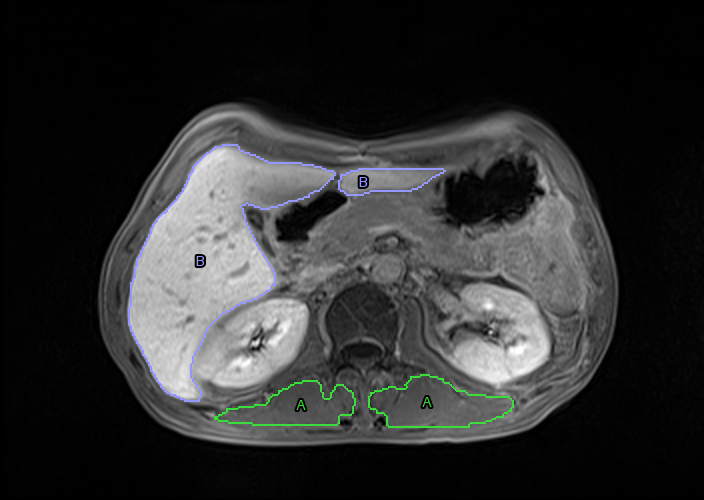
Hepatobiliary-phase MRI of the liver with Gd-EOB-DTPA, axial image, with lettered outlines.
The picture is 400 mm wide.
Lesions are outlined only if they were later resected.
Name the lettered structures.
A: back muscle group (paraspinal)
B: liver